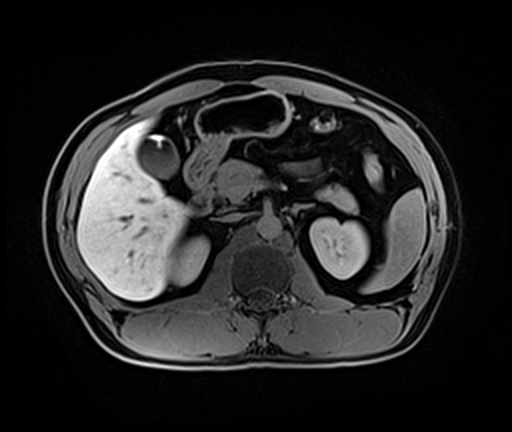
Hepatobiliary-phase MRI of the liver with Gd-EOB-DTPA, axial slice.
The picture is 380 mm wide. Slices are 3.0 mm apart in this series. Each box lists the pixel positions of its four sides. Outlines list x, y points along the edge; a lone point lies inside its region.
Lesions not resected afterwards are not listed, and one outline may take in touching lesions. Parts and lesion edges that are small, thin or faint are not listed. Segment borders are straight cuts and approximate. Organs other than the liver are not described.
Segment 5 occupies outline (126, 130) (131, 130) (139, 138) (135, 148) (137, 165) (159, 184) (161, 191) (168, 198) (183, 206) (183, 215) (141, 219) (80, 219) (84, 194) (98, 160). Segment 6 is seen at left=78, top=216, right=183, bottom=299.
This slice passes through no resected lesion.